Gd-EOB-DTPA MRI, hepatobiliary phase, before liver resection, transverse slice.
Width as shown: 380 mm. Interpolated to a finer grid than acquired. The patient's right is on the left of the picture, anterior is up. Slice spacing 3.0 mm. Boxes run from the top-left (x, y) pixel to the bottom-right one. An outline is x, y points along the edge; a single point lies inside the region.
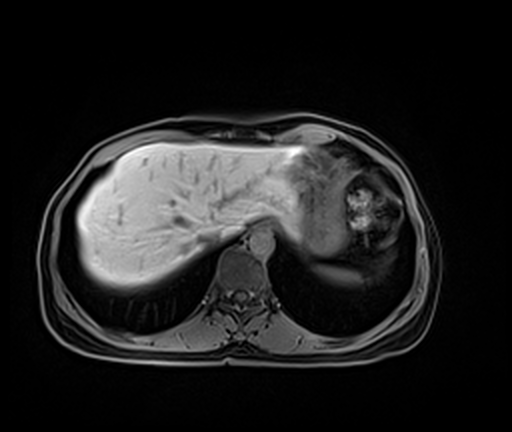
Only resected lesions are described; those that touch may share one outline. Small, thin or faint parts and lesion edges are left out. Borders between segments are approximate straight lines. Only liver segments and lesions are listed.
Couinaud segment I is seen at outline 216,222 221,222 222,224 239,224 241,229 238,229 235,233 232,233 227,237 222,237 217,233 208,233 208,228. Couinaud segment II: outline 202,144 242,148 299,148 299,153 291,166 291,179 297,188 297,205 301,212 299,237 292,237 275,215 258,215 241,225 216,221 212,186. Couinaud segment IV is seen at outline 160,142 201,144 203,148 203,161 211,186 215,216 215,223 212,223 205,233 129,175 114,167 124,154. Couinaud segment VII is seen at outline 196,242 199,249 175,269 153,281 137,285 104,283 94,277 86,267 86,262 133,260. Couinaud segment VIII is seen at outline 112,168 117,168 129,176 175,210 184,220 201,230 203,233 197,241 133,259 84,263 78,231 78,210 94,184 107,176.
This slice passes through no resected lesion.